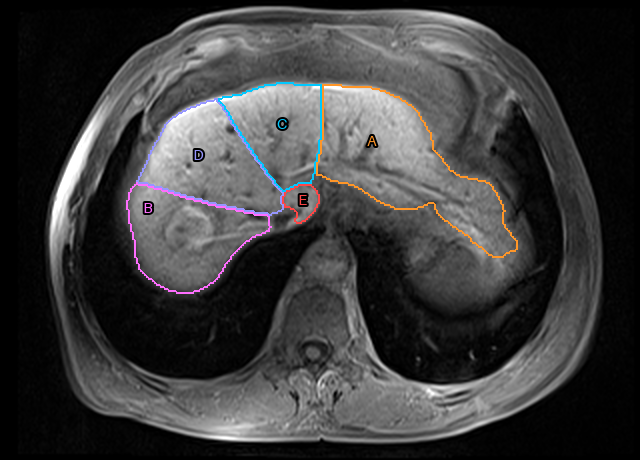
Gadoxetic acid (Gd-EOB-DTPA) enhanced liver MRI, hepatobiliary phase, transverse slice, with regions outlined and lettered.
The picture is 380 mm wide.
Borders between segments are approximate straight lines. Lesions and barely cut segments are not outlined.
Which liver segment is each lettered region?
A: S2
B: S7
C: S4
D: S8
E: S1